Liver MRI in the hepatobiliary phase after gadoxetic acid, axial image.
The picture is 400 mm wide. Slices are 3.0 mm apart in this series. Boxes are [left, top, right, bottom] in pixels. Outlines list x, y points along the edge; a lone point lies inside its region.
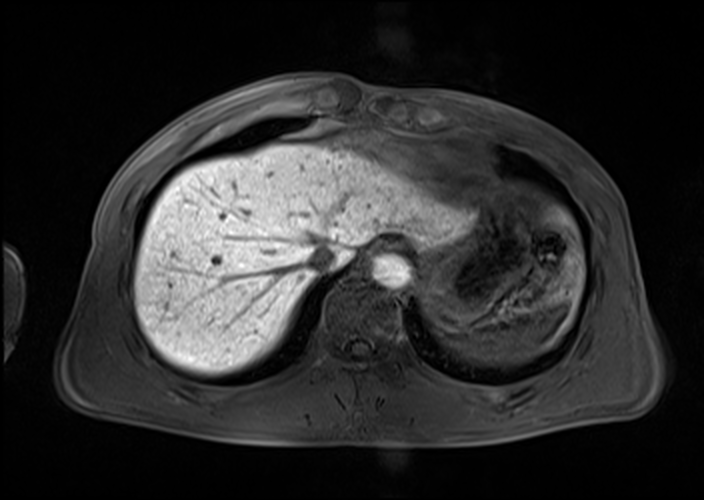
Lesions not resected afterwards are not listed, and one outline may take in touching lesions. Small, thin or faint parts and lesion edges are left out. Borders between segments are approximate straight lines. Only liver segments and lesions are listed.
Couinaud segment I occupies outline 328,242 345,244 346,246 353,248 355,250 355,257 341,269 338,269 337,271 328,271 328,266 334,257 334,254 326,247. Couinaud segment II: outline 342,148 375,158 390,172 415,184 442,204 460,210 477,210 477,225 465,239 429,251 420,251 408,243 403,233 380,233 367,245 330,241. Couinaud segment IV is seen at outline 270,144 327,144 341,148 329,239 316,239 196,163 245,154. Couinaud segment VII lies at outline 308,268 317,268 317,275 289,316 277,345 261,361 237,371 198,373 174,363 150,343 136,315 136,298 142,296 197,290 234,280 303,272. Couinaud segment VIII is seen at outline 190,164 199,164 319,240 307,260 307,269 134,297 136,258 148,214 170,178.
No lesion that was later resected is cut by this slice.